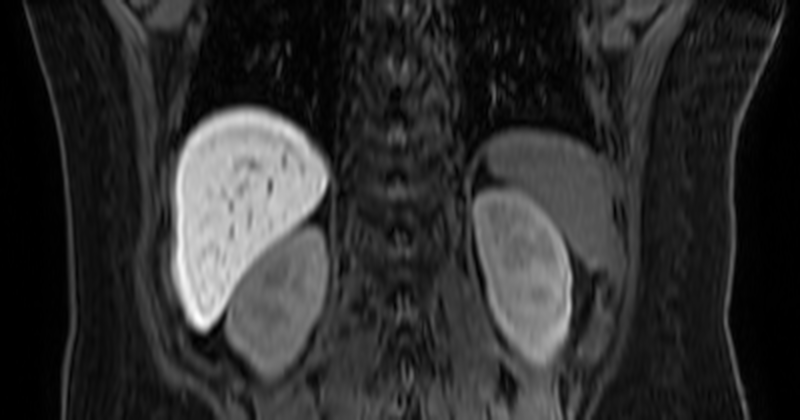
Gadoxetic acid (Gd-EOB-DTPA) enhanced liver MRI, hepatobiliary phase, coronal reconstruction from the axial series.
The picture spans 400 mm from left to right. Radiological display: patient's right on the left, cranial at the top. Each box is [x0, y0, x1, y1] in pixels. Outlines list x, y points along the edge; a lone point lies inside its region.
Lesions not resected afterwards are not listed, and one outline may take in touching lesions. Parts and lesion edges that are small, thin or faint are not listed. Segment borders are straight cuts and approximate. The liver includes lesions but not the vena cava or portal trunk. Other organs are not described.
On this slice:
- Liver: [176, 108, 325, 327]
- Spleen: outline 527,132 564,136 567,144 581,149 579,154 603,181 609,242 596,263 576,254 568,233 526,187 513,187 506,175 486,166 496,158 490,145 499,136